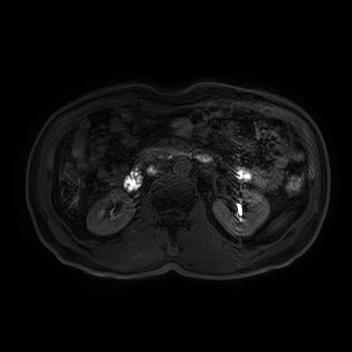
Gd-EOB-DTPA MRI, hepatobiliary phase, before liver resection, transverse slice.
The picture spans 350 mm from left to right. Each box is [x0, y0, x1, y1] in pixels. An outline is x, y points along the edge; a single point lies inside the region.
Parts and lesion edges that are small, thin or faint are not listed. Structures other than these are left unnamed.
The right paraspinal musculature is seen at [94, 228, 170, 268]. The left paraspinal musculature is seen at [179, 228, 253, 270].